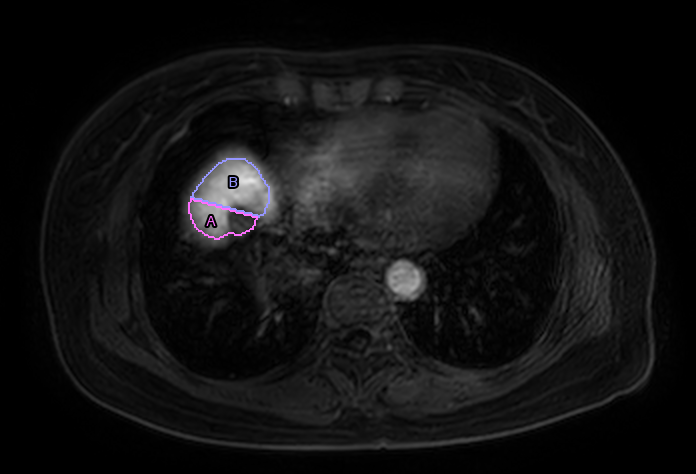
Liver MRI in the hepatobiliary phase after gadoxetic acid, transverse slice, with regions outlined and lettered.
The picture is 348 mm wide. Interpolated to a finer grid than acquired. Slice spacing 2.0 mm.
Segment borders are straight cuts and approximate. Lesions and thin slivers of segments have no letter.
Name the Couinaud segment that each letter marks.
A: segment VIII (right anterior section, superior)
B: segment IV (left medial section)